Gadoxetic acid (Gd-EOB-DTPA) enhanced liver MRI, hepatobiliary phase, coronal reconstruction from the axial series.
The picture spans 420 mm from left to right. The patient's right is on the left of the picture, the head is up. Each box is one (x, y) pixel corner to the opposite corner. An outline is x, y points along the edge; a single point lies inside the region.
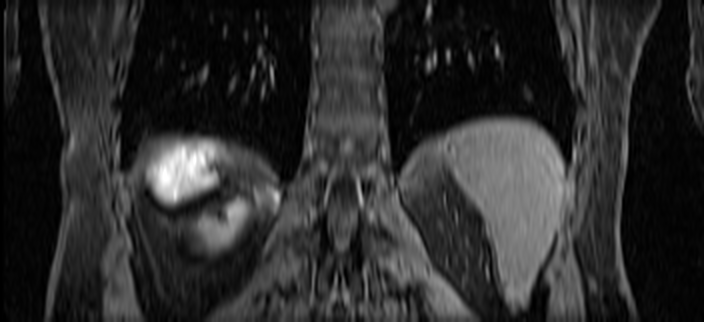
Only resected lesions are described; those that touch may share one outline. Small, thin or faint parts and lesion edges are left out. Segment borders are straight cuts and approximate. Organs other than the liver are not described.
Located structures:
- Segment 6: outline 151,161 215,161 217,179 208,190 203,190 200,195 191,195 180,205 161,205 160,197 148,179
- Segment 7: outline 171,141 214,141 215,144 213,147 213,154 217,157 217,159 216,160 154,160 154,157 155,156 160,156 162,154 162,152 166,149 166,147 170,144
No resected lesion lies on this slice.